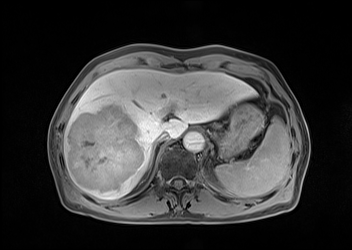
Hepatobiliary-phase MRI of the liver with Gd-EOB-DTPA, axial slice.
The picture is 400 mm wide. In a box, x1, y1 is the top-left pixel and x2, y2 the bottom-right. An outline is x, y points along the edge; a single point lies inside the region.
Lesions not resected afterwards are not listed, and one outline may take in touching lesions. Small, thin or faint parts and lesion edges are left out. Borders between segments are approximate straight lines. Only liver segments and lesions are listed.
Couinaud segment I occupies outline 173,118 179,119 187,124 187,127 176,138 172,138 165,131 160,131 160,123. Couinaud segment II: outline 193,72 222,73 245,83 257,94 236,100 214,118 205,121 187,123 177,116 174,107 175,75. Couinaud segment IV lies at outline 133,69 154,70 174,75 173,105 164,111 159,123 106,76 115,71. Couinaud segment VII: outline 149,142 152,142 144,171 128,192 116,198 102,198 86,191 73,181 67,167 67,164 69,163. Couinaud segment VIII occupies outline 104,76 159,124 160,133 152,141 67,163 65,145 72,114 87,89 96,80. The focal liver lesion lies at outline 109,105 123,106 126,113 136,125 138,134 135,140 143,150 143,160 122,184 119,190 96,193 80,187 73,181 66,162 66,139 70,127 80,113 92,114, in Couinaud segments VII and VIII, measuring 105 mm on this slice.